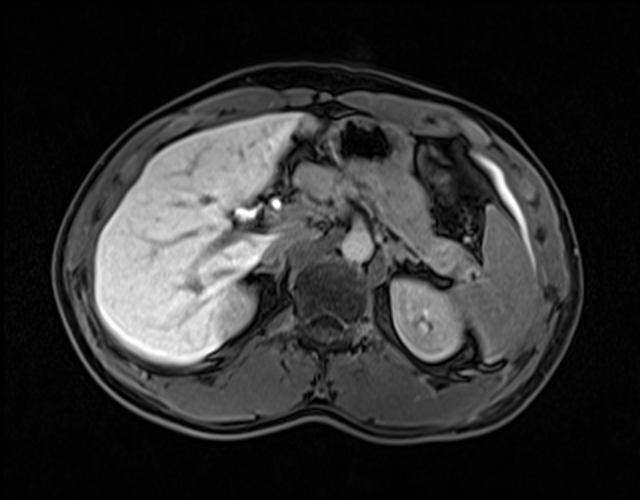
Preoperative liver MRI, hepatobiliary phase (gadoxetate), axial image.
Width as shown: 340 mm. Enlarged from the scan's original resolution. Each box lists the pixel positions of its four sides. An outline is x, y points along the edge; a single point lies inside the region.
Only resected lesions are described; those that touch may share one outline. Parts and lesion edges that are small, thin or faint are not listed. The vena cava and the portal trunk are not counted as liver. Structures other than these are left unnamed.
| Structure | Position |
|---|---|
| liver | outline (266, 114) (299, 114) (300, 118) (311, 114) (319, 129) (302, 137) (296, 123) (275, 158) (269, 181) (227, 212) (227, 225) (236, 234) (267, 236) (269, 241) (257, 261) (235, 280) (239, 303) (221, 343) (185, 363) (154, 359) (130, 347) (108, 325) (96, 299) (96, 254) (102, 230) (148, 162) (164, 148) (188, 136) and outline (478, 156) (483, 156) (497, 164) (497, 167) (503, 176) (503, 185) (511, 194) (511, 197) (517, 202) (517, 207) (521, 212) (521, 217) (525, 224) (527, 239) (524, 237) (524, 232) (520, 227) (520, 222) (518, 221) (514, 210) (502, 197) (492, 172) (478, 159) |
| spleen | outline (488, 208) (497, 210) (513, 224) (533, 270) (535, 284) (535, 309) (529, 323) (515, 341) (491, 359) (486, 357) (476, 324) (454, 297) (456, 288) (488, 279) (488, 262) (484, 257) |
| right paraspinal musculature | outline (270, 346) (277, 346) (280, 356) (297, 352) (313, 362) (309, 387) (289, 409) (253, 417) (202, 417) (184, 413) (158, 395) (158, 382) (199, 382) (223, 390) (242, 364) |
| left paraspinal musculature | outline (362, 354) (393, 360) (434, 392) (484, 376) (495, 376) (497, 389) (453, 423) (376, 423) (373, 417) (354, 417) (336, 405) (334, 360) |
| liver lesion | outline (304, 114) (311, 114) (319, 122) (319, 129) (309, 137) (302, 137) (298, 133) (298, 120); measuring 13 mm on this slice; darker than the surrounding parenchyma |